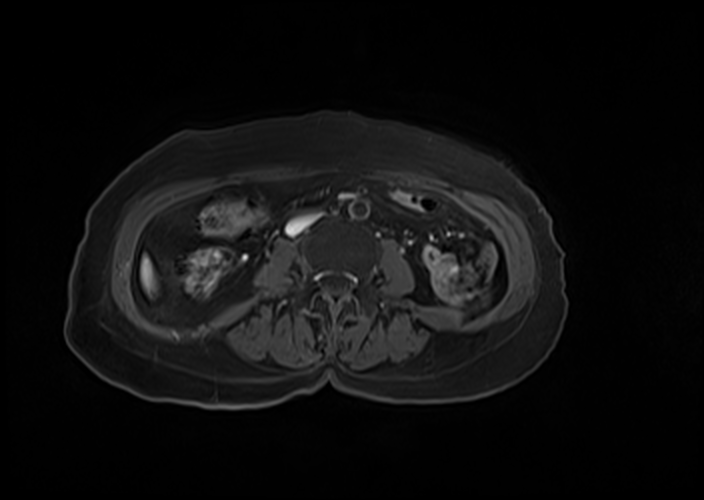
Preoperative liver MRI, hepatobiliary phase (gadoxetate), axial slice.
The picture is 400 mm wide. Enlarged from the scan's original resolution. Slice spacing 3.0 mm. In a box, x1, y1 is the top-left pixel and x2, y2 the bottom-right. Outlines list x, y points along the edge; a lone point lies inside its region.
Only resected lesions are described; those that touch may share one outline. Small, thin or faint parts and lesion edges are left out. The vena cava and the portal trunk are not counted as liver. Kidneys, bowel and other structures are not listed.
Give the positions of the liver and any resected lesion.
The liver lies at x1=140 y1=258 x2=155 y2=291.
This slice passes through no resected lesion.